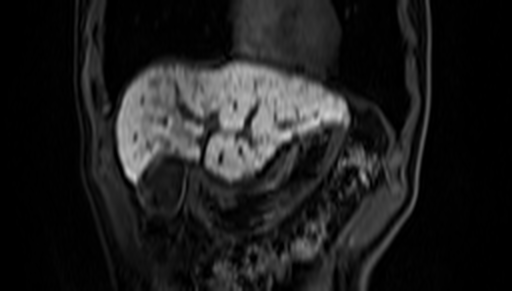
Gd-EOB-DTPA MRI, hepatobiliary phase, before liver resection, coronal reconstruction from the axial series.
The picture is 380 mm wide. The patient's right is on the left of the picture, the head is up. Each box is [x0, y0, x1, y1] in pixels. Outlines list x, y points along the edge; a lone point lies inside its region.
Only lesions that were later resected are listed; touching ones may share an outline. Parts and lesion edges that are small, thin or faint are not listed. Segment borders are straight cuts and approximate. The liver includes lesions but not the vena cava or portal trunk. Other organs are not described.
The liver is seen at [118, 61, 353, 181].
This slice passes through no resected lesion.